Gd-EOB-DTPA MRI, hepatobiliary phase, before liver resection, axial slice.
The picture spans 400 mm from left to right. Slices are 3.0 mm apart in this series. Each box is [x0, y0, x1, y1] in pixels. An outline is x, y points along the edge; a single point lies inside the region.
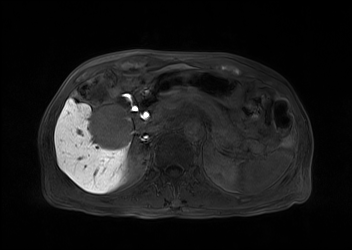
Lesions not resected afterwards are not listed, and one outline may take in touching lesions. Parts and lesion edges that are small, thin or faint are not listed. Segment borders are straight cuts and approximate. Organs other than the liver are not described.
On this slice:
- Segment V: outline 70,98 73,99 76,104 88,104 92,112 96,111 99,107 110,104 119,104 123,106 134,122 132,140 55,142 55,128 57,122 65,103
- Segment VI: outline 86,142 130,142 126,151 123,181 112,191 106,193 90,193 78,185 58,165 55,143
- Hepatic lesion: outline 110,104 119,104 123,106 134,122 134,133 132,138 124,145 114,148 102,145 95,138 95,134 90,125 90,119 95,111 99,107; located in segment V; longest diameter 53 mm here; hypointense relative to the liver